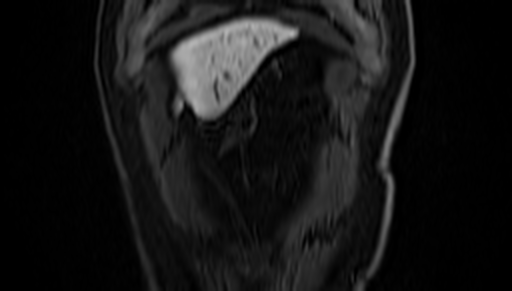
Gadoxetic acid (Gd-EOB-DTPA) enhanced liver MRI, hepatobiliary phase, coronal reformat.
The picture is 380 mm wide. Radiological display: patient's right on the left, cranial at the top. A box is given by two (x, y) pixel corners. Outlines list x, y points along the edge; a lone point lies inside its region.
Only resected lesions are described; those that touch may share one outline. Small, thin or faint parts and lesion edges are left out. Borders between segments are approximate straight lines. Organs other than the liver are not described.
{"segment II": "outline (249, 16) (266, 16) (268, 20) (276, 20) (286, 28) (296, 28) (297, 35) (271, 47) (261, 57) (256, 68) (186, 67) (194, 63) (194, 57) (198, 53) (210, 47) (208, 33) (211, 28) (231, 24) (233, 20) (247, 20)", "segment III": "outline (185, 68) (253, 71) (219, 116) (198, 116) (182, 91) (180, 73)", "segment IV": "outline (201, 32) (207, 33) (209, 47) (205, 47) (202, 52) (198, 52) (193, 57) (193, 63) (186, 64) (183, 71) (180, 72) (172, 59) (178, 45) (183, 40) (189, 40) (191, 36) (199, 36)"}
This slice passes through no resected lesion.